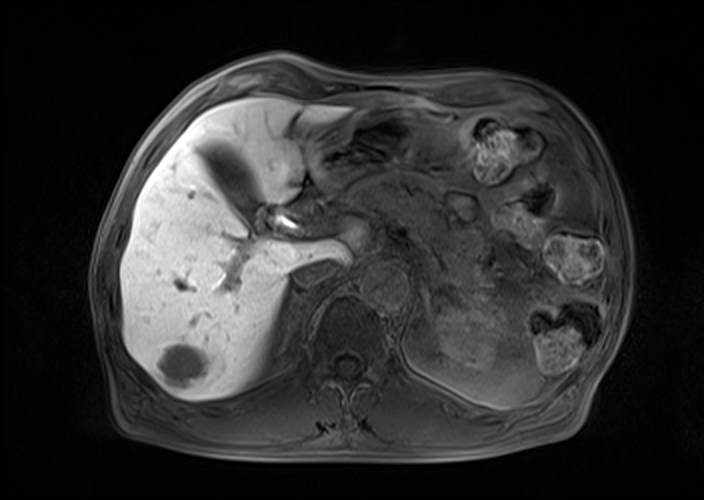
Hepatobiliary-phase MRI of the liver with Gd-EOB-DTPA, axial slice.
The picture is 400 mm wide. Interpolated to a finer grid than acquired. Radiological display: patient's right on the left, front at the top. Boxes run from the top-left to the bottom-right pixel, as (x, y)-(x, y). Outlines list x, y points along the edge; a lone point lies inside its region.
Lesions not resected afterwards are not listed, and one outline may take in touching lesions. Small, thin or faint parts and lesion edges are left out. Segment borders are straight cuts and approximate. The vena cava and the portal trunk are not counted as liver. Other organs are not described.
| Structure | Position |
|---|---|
| liver | outline (246, 98) (281, 98) (299, 106) (281, 134) (301, 154) (297, 193) (274, 203) (248, 156) (231, 139) (195, 146) (209, 179) (231, 202) (252, 240) (337, 240) (351, 252) (351, 263) (326, 257) (290, 271) (255, 373) (225, 397) (186, 401) (168, 393) (126, 349) (120, 260) (134, 206) (152, 168) (200, 114) and box (300, 106)-(353, 123) and point (353, 237) |
| spleen | (518, 370)-(539, 399) |
| hepatic lesion | (156, 344)-(209, 387); located in segment VI; 31 mm across on this slice; darker than the surrounding parenchyma |